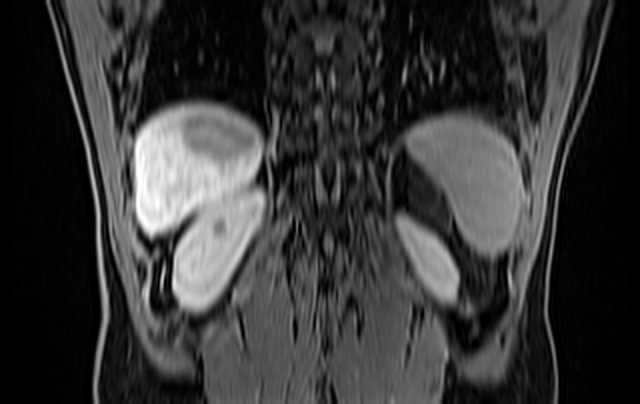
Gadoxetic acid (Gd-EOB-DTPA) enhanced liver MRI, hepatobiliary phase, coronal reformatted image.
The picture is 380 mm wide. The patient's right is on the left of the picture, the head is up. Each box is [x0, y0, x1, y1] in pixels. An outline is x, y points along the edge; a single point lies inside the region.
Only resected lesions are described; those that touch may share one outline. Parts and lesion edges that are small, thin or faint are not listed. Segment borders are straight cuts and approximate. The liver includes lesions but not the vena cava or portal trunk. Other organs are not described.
The liver lies at [134, 101, 261, 236]. The spleen occupies [412, 116, 517, 251]. The liver lesion lies at [180, 101, 261, 171], lying in segment VII, 50 mm across on this slice, hypointense to the surrounding liver.